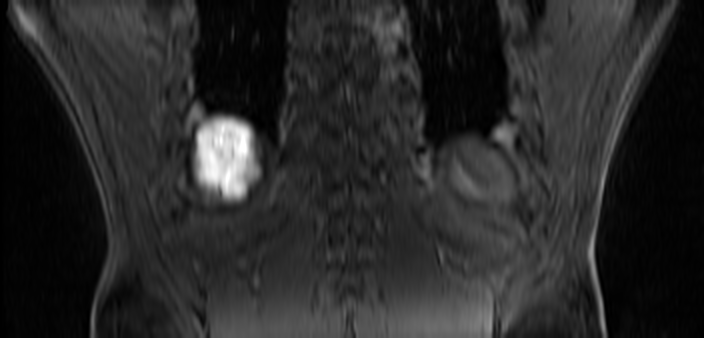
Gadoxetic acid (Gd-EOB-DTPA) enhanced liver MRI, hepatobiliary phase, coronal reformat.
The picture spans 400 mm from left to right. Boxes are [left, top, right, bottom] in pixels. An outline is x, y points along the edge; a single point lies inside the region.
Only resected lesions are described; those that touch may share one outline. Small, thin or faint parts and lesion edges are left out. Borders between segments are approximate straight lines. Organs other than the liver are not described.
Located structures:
- Segment 6: outline 197,147 260,148 261,151 255,154 259,162 253,165 261,170 259,178 247,186 247,194 240,200 225,200 220,189 203,189 194,183 200,178 200,170 190,159 196,157
- Segment 7: outline 209,116 234,116 236,121 248,121 253,128 249,146 199,147 198,133
No resected lesion lies on this slice.